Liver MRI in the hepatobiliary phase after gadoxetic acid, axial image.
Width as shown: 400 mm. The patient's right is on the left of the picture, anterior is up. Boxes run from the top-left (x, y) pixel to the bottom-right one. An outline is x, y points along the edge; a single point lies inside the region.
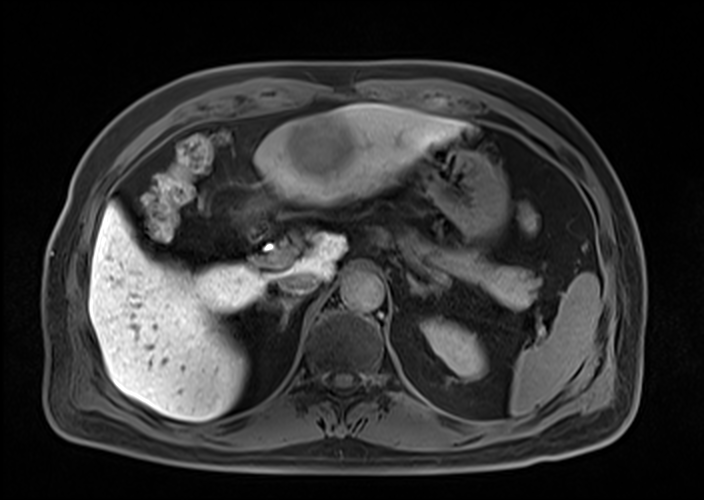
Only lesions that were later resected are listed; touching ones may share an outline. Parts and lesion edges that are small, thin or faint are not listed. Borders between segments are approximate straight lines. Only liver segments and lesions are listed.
Located structures:
- Segment I: outline 316,232 331,232 336,236 345,236 347,249 343,250 339,259 335,262 333,277 329,281 320,279 313,273 294,273 282,277 280,273 282,270 287,270 312,251 314,247 312,236
- Segment III: (254, 102) to (467, 205)
- Segment V: outline 108,202 117,206 141,255 158,266 177,266 190,274 199,274 214,266 247,264 262,274 269,274 271,279 257,299 235,311 88,319 88,272
- Segment VI: (90, 312) to (247, 421)
- Lesion: (284, 118) to (353, 179); in segment III; measuring 41 mm on this slice; hypointense relative to the liver